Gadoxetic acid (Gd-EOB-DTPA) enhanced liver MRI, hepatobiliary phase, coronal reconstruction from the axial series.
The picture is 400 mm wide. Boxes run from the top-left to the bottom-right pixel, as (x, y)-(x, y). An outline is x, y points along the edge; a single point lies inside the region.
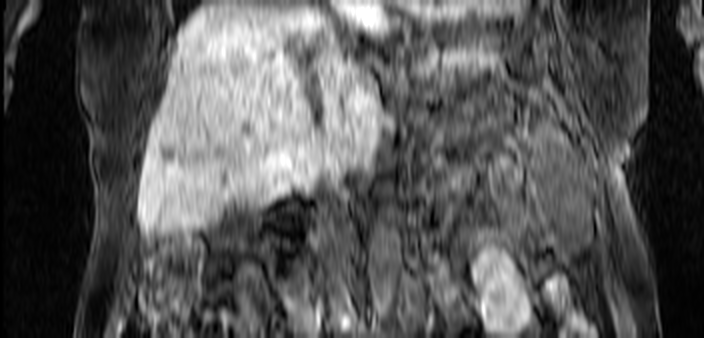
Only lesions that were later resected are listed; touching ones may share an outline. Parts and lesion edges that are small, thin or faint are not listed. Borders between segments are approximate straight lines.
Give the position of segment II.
(448, 63).
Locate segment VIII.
Outline (228, 0) (296, 5) (321, 22) (321, 37) (333, 38) (326, 47) (315, 47) (291, 36) (283, 48) (293, 54) (291, 67) (312, 116) (156, 115) (178, 38) (185, 26) (198, 25) (190, 17) (205, 5).
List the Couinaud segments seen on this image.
Segments I, II, V, VI and VIII.
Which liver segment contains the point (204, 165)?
Segment V.
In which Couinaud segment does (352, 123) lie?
Segment I.